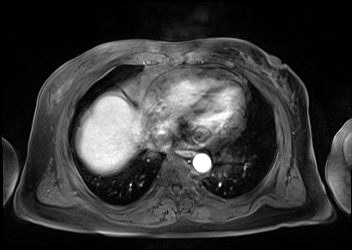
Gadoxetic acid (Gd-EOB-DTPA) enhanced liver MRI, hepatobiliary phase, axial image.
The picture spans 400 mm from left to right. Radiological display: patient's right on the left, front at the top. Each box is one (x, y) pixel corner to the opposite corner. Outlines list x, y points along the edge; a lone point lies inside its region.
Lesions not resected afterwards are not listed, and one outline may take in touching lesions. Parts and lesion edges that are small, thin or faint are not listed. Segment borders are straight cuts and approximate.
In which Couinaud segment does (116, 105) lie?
S4.
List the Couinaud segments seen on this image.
S4, S7 and S8.